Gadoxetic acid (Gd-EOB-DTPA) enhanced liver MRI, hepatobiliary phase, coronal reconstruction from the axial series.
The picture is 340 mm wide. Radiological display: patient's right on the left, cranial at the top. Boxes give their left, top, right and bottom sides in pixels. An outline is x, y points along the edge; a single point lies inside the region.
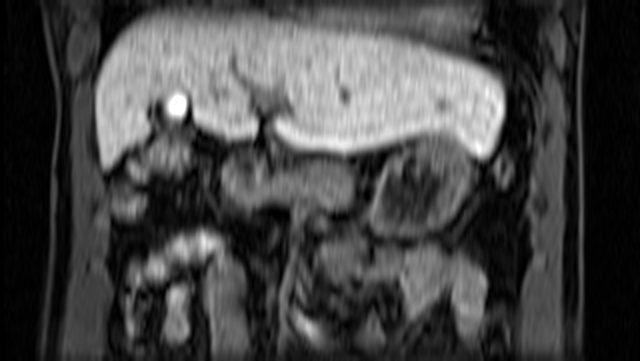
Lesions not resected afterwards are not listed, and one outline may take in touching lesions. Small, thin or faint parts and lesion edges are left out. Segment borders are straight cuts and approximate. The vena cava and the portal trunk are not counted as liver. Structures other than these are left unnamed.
Anatomy and findings:
- Liver: left=96, top=6, right=503, bottom=167
No resected lesion lies on this slice.